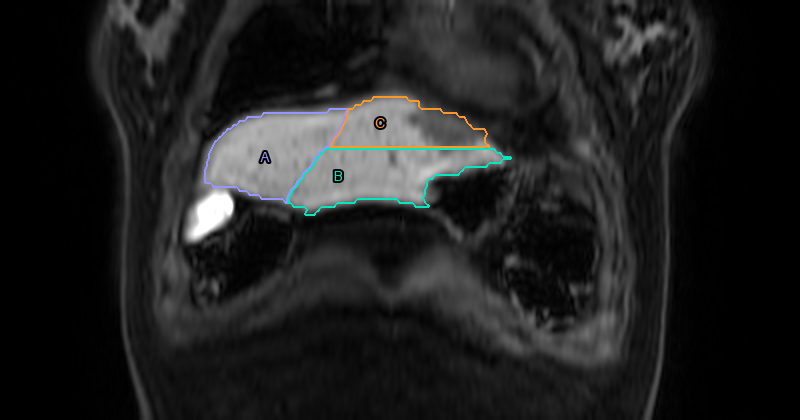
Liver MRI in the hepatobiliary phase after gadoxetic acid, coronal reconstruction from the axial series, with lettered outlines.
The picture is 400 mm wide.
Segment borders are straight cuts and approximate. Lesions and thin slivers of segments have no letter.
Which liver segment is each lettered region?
A: Couinaud segment IV
B: Couinaud segment III
C: Couinaud segment II